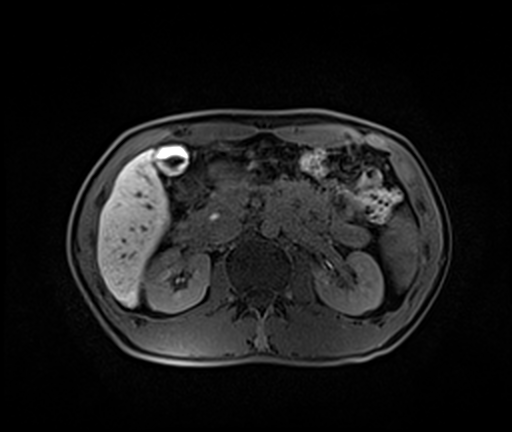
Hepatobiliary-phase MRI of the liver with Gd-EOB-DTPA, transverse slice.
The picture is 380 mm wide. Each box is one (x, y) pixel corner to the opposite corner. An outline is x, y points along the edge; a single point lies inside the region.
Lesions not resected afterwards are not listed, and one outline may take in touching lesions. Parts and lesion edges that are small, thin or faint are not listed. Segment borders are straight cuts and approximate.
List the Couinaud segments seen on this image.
Segments V and VI.
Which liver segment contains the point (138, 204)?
Segment V (right anterior section, inferior).
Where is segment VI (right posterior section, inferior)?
Outline 126,232 161,232 141,268 135,305 122,303 110,291 98,263 98,236.
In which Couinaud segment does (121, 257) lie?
Segment VI (right posterior section, inferior).